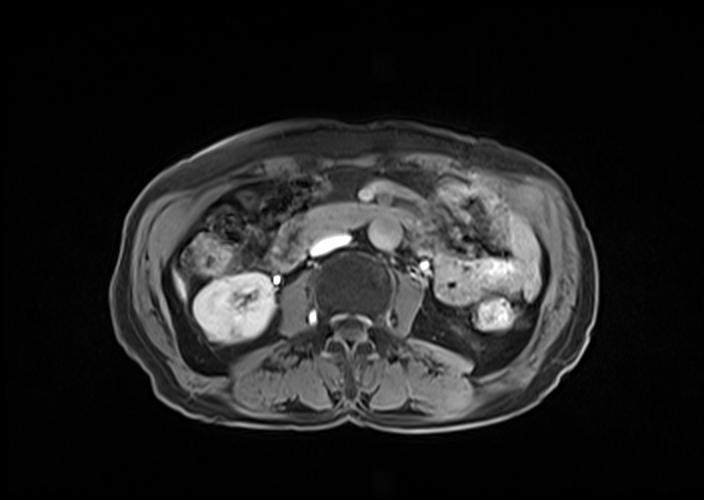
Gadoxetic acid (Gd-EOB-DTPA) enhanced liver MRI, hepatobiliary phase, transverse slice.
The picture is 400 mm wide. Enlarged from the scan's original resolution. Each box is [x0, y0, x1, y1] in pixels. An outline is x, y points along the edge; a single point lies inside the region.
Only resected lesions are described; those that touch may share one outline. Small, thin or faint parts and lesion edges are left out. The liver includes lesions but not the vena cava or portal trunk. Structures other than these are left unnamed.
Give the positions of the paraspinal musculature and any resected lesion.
The right paraspinal musculature occupies [234, 358, 341, 411]. The left paraspinal musculature occupies [362, 360, 473, 415].
No resected lesion lies on this slice.